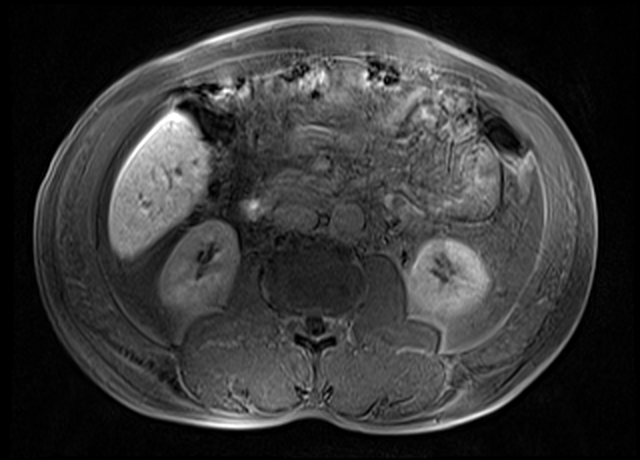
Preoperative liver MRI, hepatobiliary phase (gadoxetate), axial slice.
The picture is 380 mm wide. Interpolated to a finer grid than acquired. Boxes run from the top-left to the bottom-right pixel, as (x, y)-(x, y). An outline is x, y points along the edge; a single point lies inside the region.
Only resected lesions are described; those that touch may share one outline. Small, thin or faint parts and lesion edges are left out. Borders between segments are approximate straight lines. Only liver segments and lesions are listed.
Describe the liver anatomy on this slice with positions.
Segment V: (114, 114)-(207, 199). Segment VI is seen at (110, 190)-(191, 255).
No resected lesion lies on this slice.